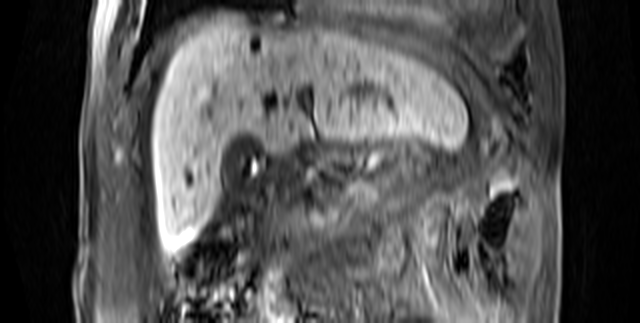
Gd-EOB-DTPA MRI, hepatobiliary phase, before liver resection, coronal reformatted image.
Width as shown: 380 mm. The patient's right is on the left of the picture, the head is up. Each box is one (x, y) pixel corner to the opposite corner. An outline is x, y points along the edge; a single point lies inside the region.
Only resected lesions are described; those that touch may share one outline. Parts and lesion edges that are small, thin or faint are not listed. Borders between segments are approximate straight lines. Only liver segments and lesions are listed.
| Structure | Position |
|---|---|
| segment II | outline 327,30 346,30 354,40 370,40 372,45 392,45 394,50 406,50 409,56 415,56 423,66 429,66 443,79 317,80 326,49 |
| segment III | outline 315,80 444,80 459,97 467,117 461,145 436,145 434,140 427,140 424,135 365,135 362,140 329,140 318,129 314,119 |
| segment IV | outline 232,10 235,15 242,15 253,30 325,31 323,59 313,85 301,85 293,92 295,104 309,122 309,129 289,150 268,150 258,135 253,135 250,130 236,130 234,102 230,94 |
| segment V | outline 157,106 233,106 235,134 225,142 221,152 219,190 215,193 207,220 177,251 164,251 160,235 152,150 |
| segment VIII | outline 215,10 231,10 229,94 233,105 158,105 166,71 178,46 186,39 190,21 212,15 |
This slice passes through no resected lesion.